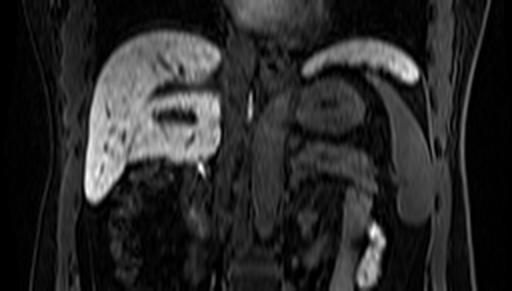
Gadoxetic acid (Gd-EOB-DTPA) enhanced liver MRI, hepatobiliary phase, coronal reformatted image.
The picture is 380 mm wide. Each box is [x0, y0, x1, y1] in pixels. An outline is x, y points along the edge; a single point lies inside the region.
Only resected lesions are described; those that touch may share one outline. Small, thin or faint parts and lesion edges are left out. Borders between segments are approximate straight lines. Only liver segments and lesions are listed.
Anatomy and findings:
- Couinaud segment II: outline 343,40 380,40 382,44 399,49 409,57 417,73 413,83 373,60 326,60 314,72 304,71 304,65 312,57
- Couinaud segment V: outline 93,105 173,105 155,112 153,120 178,121 180,125 198,124 194,105 217,105 219,140 212,153 192,161 173,161 171,157 126,161 99,200 91,201 84,179
- Couinaud segment VIII: outline 157,28 192,32 194,36 200,36 217,49 219,59 201,86 215,94 217,104 94,104 98,77 112,53 133,36 139,36 141,32 155,32
No resected lesion lies on this slice.